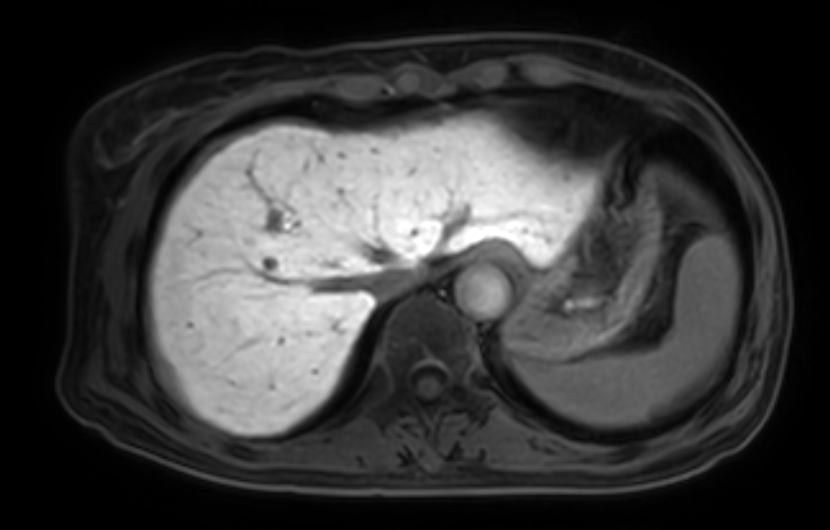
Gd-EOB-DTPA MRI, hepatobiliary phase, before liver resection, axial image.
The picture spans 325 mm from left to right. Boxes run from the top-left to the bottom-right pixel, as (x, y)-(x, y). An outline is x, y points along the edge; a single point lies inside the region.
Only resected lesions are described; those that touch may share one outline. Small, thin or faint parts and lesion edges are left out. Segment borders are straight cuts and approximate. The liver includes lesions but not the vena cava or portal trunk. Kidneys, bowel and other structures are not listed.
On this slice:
- Liver: (152, 118)-(594, 434)
- Spleen: outline (715, 237) (733, 251) (738, 300) (714, 363) (684, 394) (634, 421) (589, 425) (545, 404) (520, 376) (512, 359) (553, 368) (656, 349) (673, 329) (676, 283) (684, 260) (696, 244)